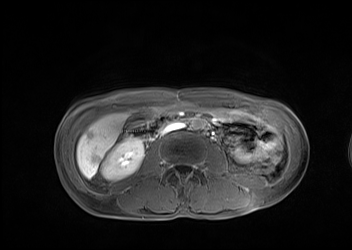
Gadoxetic acid (Gd-EOB-DTPA) enhanced liver MRI, hepatobiliary phase, axial slice.
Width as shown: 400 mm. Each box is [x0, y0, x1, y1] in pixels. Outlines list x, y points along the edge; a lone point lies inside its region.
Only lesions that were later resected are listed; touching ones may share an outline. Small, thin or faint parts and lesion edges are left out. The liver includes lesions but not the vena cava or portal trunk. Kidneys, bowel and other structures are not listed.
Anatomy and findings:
- Liver: outline 120,113 130,113 130,115 122,125 121,131 116,136 114,143 100,160 96,173 89,179 85,178 79,168 77,158 77,142 80,136 93,123 110,114
- Right back muscle group (paraspinal): [116, 179, 180, 212]
- Left back muscle group (paraspinal): [189, 177, 249, 211]